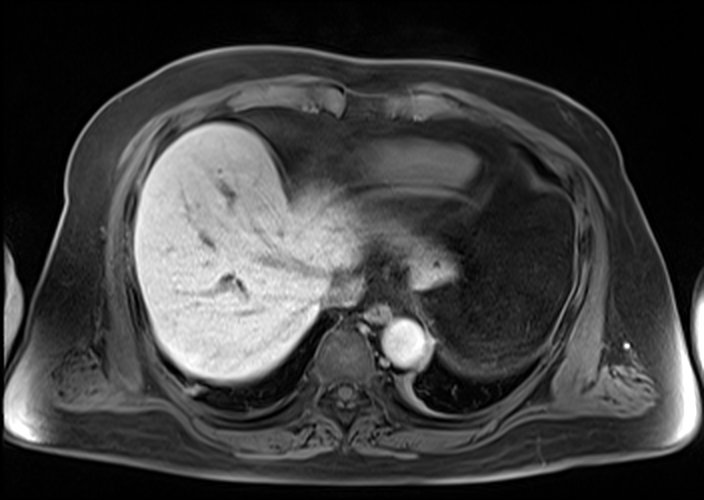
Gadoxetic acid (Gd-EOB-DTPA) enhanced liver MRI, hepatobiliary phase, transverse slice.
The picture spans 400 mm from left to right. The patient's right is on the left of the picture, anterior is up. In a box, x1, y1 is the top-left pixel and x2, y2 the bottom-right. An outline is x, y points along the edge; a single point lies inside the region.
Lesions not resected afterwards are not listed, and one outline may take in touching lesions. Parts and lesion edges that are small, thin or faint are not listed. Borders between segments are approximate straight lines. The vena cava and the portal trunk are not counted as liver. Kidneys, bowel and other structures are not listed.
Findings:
- Liver: x1=134 y1=124 x2=363 y2=381 and x1=406 y1=248 x2=455 y2=289
This slice passes through no resected lesion.